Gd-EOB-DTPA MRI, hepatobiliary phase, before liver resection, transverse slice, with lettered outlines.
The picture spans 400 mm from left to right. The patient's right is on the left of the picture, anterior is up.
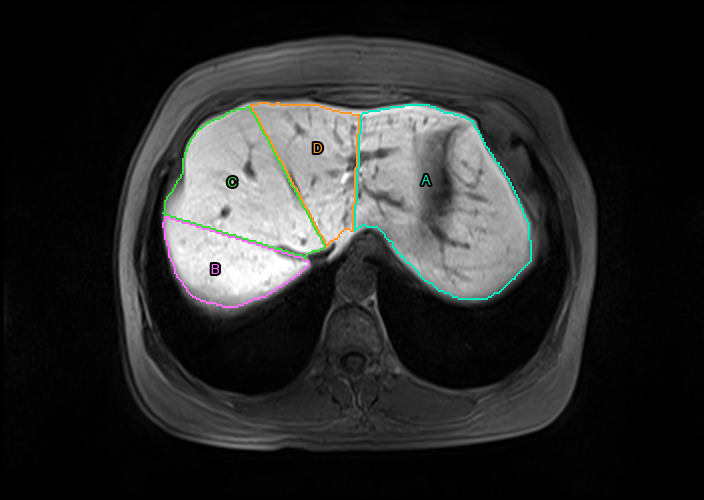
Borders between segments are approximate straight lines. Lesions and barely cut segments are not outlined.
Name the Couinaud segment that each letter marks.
A: segment II (left lateral section, superior)
B: segment VII (right posterior section, superior)
C: segment VIII (right anterior section, superior)
D: segment IV (left medial section)